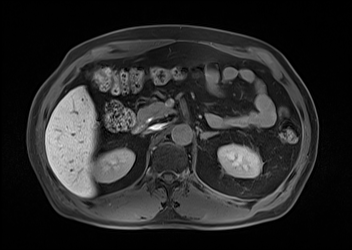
Preoperative liver MRI, hepatobiliary phase (gadoxetate), axial slice.
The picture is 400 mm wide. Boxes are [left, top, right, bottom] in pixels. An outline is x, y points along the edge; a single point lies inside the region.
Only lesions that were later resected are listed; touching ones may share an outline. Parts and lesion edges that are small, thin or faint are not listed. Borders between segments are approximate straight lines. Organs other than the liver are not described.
Couinaud segment V is seen at (74, 119). Couinaud segment VI: (70, 161).
This slice passes through no resected lesion.